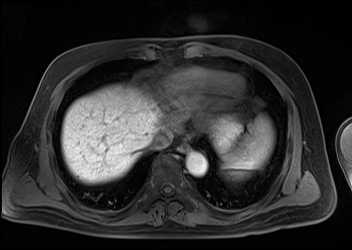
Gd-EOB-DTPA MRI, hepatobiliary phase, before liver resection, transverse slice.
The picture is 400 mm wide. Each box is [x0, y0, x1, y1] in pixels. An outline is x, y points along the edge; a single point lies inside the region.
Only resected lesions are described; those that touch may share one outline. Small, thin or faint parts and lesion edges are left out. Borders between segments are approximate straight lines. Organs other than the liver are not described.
Segment II is seen at [214, 121, 243, 152]. Segment IV: outline 117,87 130,89 141,93 148,98 149,101 153,104 155,112 158,115 158,119 161,122 159,132 90,95 102,90. Segment VII: outline 140,151 140,154 127,172 124,172 117,178 111,180 108,179 102,182 82,181 77,178 69,168 69,167 76,165. Segment VIII is seen at outline 87,96 97,99 158,133 152,138 149,145 141,148 139,151 69,166 67,161 64,160 61,148 61,132 65,112 74,100 79,100.
This slice passes through no resected lesion.